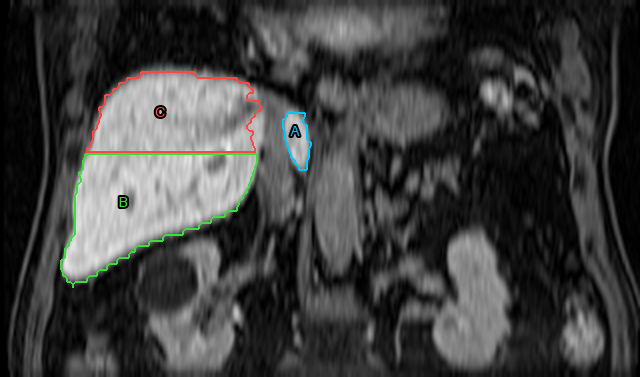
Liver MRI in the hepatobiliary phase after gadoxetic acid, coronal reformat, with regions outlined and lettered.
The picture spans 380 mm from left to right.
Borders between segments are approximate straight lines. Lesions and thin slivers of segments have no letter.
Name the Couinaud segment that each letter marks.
A: S1
B: S5
C: S8